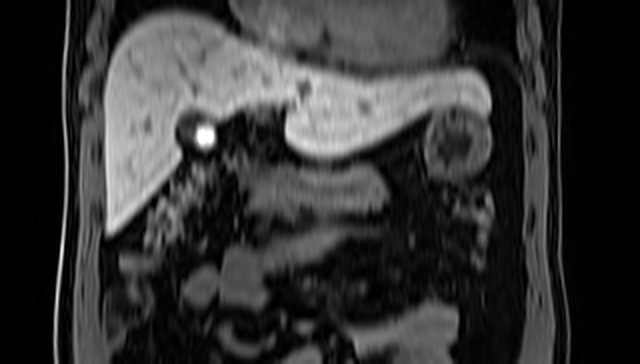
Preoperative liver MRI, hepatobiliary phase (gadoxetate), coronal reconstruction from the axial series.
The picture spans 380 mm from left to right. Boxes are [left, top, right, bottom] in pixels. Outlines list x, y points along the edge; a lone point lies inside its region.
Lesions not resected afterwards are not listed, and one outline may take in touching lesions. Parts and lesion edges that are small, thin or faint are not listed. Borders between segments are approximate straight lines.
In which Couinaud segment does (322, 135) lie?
S3.
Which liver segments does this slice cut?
S2, S3, S4, S5 and S8.
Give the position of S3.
Outline 286,111 420,111 421,114 415,125 403,125 399,135 385,135 370,151 353,151 350,156 337,156 334,161 313,161 310,156 297,156 290,142 284,140 282,127 288,119.
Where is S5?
Outline 104,126 175,126 175,140 183,158 177,163 173,175 165,176 155,195 149,196 139,208 137,216 133,216 120,232 112,232 110,237 104,236 104,228 108,226 104,221.